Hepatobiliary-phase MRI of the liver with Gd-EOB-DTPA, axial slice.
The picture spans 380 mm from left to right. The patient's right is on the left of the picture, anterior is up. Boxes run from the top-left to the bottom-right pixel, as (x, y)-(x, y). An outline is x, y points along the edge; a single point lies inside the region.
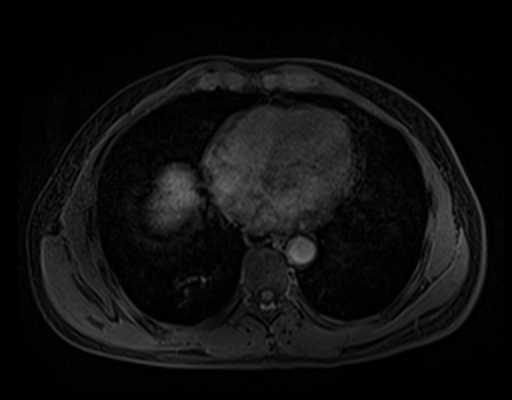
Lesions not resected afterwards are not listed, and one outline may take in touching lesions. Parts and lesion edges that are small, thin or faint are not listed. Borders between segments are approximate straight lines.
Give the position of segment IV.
Outline (172, 170) (179, 170) (180, 172) (183, 172) (189, 178) (189, 189) (185, 185) (182, 185) (181, 183) (174, 181) (171, 177) (168, 177) (168, 174).
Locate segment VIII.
Outline (166, 176) (185, 186) (191, 192) (193, 199) (191, 205) (183, 212) (181, 217) (171, 223) (160, 223) (156, 221) (152, 213) (152, 202) (158, 195) (162, 180).
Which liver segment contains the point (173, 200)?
Segment VIII.
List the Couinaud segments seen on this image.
Segments IV and VIII.